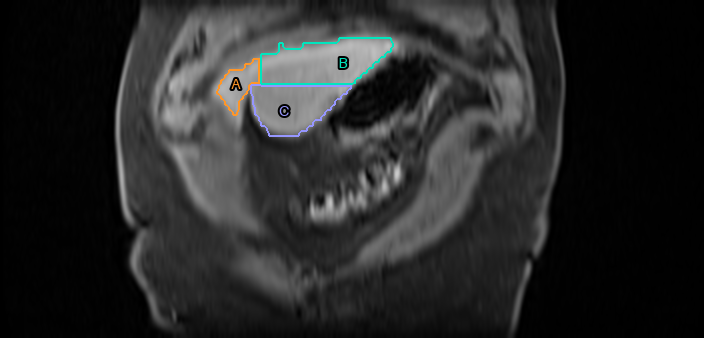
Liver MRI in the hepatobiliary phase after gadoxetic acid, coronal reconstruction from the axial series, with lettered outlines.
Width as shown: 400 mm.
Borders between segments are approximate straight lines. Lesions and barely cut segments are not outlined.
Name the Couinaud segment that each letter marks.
A: segment IV (left medial section)
B: segment II (left lateral section, superior)
C: segment III (left lateral section, inferior)